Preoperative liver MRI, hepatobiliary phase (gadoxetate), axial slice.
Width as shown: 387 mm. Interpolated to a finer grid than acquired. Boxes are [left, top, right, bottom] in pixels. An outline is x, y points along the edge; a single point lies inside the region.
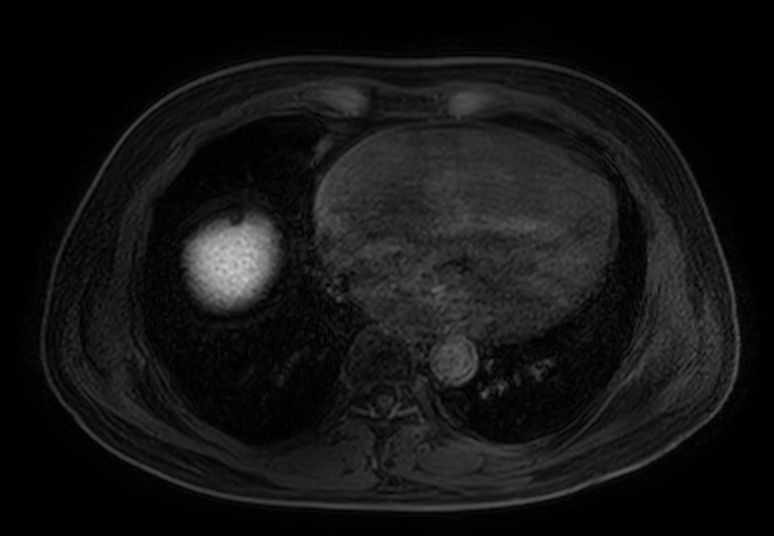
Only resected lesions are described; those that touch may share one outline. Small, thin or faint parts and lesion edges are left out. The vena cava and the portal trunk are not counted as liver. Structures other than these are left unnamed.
{"liver": "[188, 208, 277, 307]"}
No lesion that was later resected is cut by this slice.